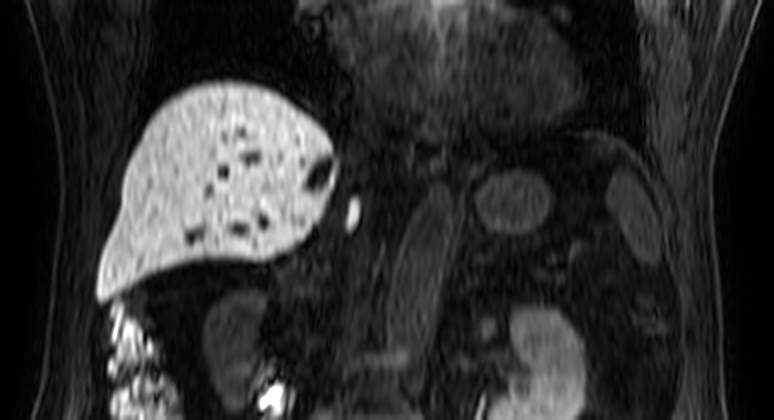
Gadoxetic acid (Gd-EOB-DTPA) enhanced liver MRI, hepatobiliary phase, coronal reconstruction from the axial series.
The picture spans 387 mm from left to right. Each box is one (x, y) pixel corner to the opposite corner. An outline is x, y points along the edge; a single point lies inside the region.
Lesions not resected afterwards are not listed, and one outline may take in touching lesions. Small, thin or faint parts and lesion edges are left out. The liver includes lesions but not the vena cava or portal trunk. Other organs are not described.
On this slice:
- Liver: outline 211,80 262,84 294,104 301,116 321,129 331,145 337,173 321,218 302,239 281,247 282,255 171,263 166,271 143,271 113,291 108,299 99,299 102,257 120,218 128,169 148,121 160,105 163,107 179,92
- Spleen: outline 619,168 635,173 659,225 657,238 661,246 654,267 643,263 642,257 632,250 620,226 620,217 608,202 608,189